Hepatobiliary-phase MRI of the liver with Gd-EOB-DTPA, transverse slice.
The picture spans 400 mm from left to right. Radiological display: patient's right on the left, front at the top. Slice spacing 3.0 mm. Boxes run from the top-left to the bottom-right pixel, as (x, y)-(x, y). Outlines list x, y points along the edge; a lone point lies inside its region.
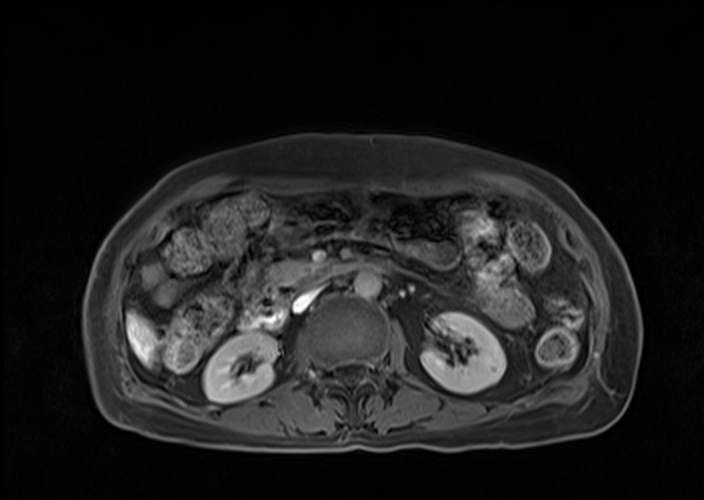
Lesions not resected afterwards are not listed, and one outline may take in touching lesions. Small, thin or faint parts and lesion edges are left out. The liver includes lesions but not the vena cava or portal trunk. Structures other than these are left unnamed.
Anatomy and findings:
- Liver: outline (128, 310) (139, 314) (151, 326) (153, 332) (153, 363) (151, 365) (144, 365) (140, 361) (132, 344) (128, 341) (128, 332) (126, 331) (126, 314)
- Right paraspinal muscle group (erector spinae): outline (296, 392) (309, 396) (314, 406) (319, 406) (324, 398) (337, 400) (345, 408) (343, 421) (337, 424) (333, 433) (256, 433) (226, 425) (222, 419) (226, 410) (250, 406) (267, 408)
- Left paraspinal muscle group (erector spinae): outline (402, 390) (427, 396) (440, 410) (446, 404) (473, 402) (483, 406) (483, 413) (455, 427) (422, 429) (420, 424) (430, 421) (426, 417) (407, 427) (394, 425) (380, 431) (368, 421) (368, 400) (381, 396) (387, 408)
This slice passes through no resected lesion.